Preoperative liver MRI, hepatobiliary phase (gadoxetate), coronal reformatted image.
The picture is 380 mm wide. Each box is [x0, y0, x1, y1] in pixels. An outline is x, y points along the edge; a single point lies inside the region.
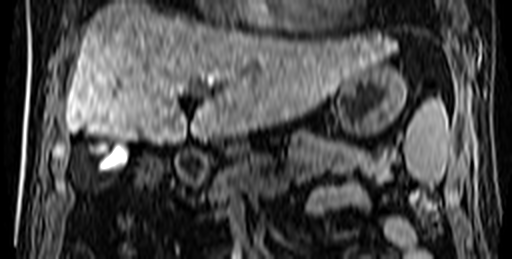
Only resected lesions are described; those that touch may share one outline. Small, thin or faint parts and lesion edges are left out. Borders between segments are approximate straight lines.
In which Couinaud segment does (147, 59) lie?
Couinaud segment IV.
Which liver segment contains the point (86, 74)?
Couinaud segment VIII.
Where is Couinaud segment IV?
[86, 0, 203, 141].
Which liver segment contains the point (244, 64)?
Couinaud segment II.
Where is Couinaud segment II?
[200, 24, 395, 92].
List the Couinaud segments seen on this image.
Couinaud segments II, III, IV, V and VIII.